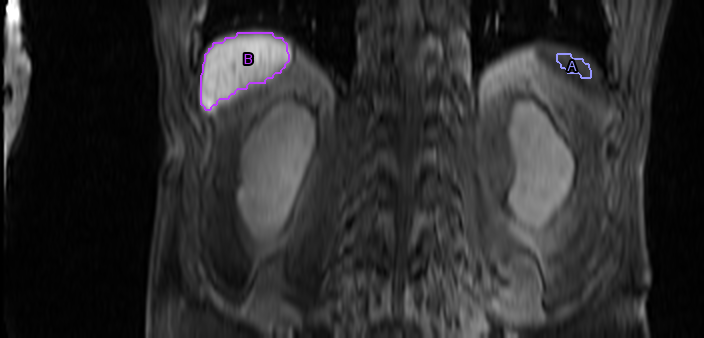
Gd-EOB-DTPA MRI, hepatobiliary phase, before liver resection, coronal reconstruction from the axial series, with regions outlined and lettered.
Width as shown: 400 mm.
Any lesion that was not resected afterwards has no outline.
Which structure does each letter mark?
A: spleen
B: liver